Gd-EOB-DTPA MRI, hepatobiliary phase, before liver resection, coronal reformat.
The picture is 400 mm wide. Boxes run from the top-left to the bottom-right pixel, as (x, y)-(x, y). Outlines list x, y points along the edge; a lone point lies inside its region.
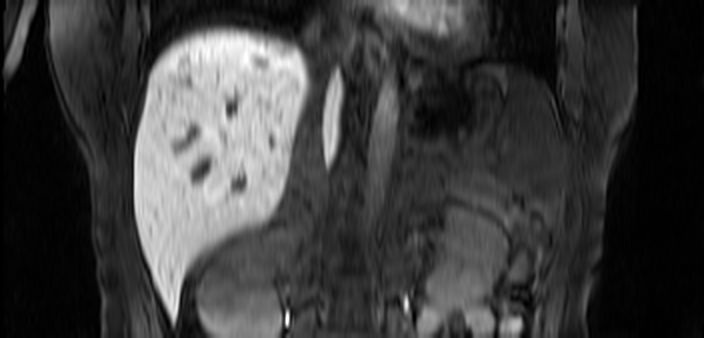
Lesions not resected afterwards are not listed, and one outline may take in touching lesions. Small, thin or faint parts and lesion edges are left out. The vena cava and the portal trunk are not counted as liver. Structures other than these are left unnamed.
On this slice:
- Liver: outline (205, 21) (244, 21) (246, 26) (264, 26) (275, 37) (294, 42) (305, 59) (309, 93) (301, 101) (297, 130) (291, 138) (289, 172) (279, 204) (262, 226) (249, 226) (234, 237) (223, 237) (207, 252) (197, 254) (181, 281) (172, 326) (136, 225) (134, 149) (150, 70) (175, 37) (191, 26) (203, 26) and outline (333, 69) (341, 70) (341, 88) (343, 93) (341, 96) (341, 109) (339, 112) (337, 151) (335, 157) (331, 157) (329, 162) (325, 163) (324, 149) (322, 146) (322, 112) (324, 109) (326, 91) (330, 83) (330, 75)
- Spleen: outline (517, 79) (528, 79) (531, 85) (537, 85) (551, 112) (555, 141) (559, 143) (561, 172) (537, 194) (524, 194) (522, 189) (515, 189) (512, 175) (506, 172) (512, 162) (506, 112) (512, 98) (512, 85)
No resected lesion lies on this slice.